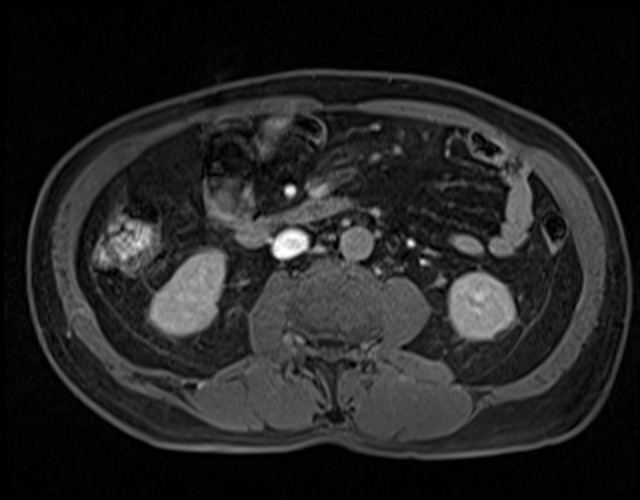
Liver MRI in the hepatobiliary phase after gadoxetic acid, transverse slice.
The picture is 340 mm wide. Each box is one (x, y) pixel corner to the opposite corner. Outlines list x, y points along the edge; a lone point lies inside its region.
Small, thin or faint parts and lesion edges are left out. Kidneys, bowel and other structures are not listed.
The right paraspinal muscle group (erector spinae) occupies (192, 374) to (321, 431). The left paraspinal muscle group (erector spinae) is seen at (338, 370) to (471, 437).